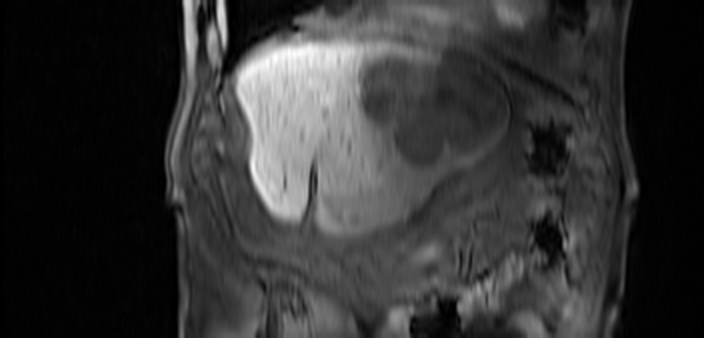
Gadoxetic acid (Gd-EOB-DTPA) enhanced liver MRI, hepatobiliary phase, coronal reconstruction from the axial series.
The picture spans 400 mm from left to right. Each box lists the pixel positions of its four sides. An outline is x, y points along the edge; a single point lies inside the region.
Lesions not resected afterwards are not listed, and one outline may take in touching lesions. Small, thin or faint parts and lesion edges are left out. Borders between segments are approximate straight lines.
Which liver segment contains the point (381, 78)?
Segment 2.
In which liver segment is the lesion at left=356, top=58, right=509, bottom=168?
Segment 2, partly also segment 3.
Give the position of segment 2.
Outline (346, 37) (384, 37) (387, 42) (402, 42) (405, 48) (435, 48) (437, 53) (454, 53) (457, 58) (476, 58) (479, 67) (490, 69) (503, 85) (509, 96) (509, 115) (338, 115) (348, 51).
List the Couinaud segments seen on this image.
Segments 2, 3 and 4.
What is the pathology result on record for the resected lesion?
Hepatocellular carcinoma.